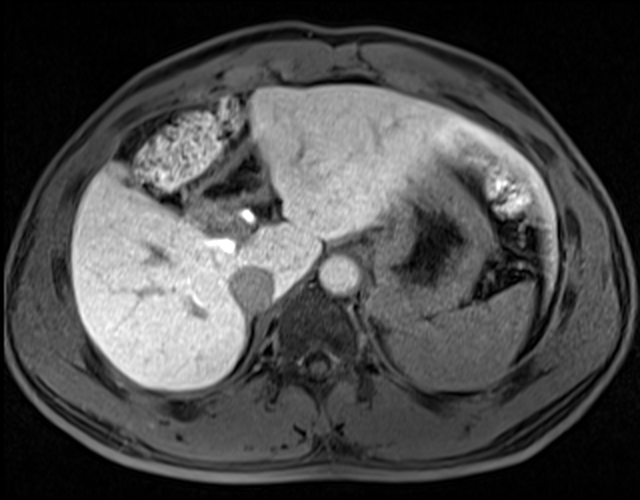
Preoperative liver MRI, hepatobiliary phase (gadoxetate), axial slice.
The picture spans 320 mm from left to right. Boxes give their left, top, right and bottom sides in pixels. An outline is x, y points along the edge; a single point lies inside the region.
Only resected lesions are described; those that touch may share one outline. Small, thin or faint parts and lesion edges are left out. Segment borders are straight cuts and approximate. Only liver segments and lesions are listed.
Findings:
- Segment 1: left=238, top=222, right=321, bottom=297
- Segment 3: outline (344, 84) (383, 88) (443, 108) (527, 160) (553, 206) (553, 285) (548, 283) (550, 234) (534, 184) (511, 159) (479, 143) (432, 155) (363, 227) (320, 239) (286, 221) (272, 170) (254, 137) (252, 98) (262, 88)
- Segment 7: outline (76, 226) (225, 276) (227, 291) (243, 318) (241, 349) (229, 371) (213, 383) (185, 389) (150, 387) (126, 375) (94, 341) (80, 315) (74, 287)
- Segment 8: outline (110, 166) (121, 170) (126, 188) (143, 194) (206, 240) (219, 242) (237, 254) (239, 267) (226, 277) (76, 225) (80, 204) (92, 180)
No resected lesion lies on this slice.